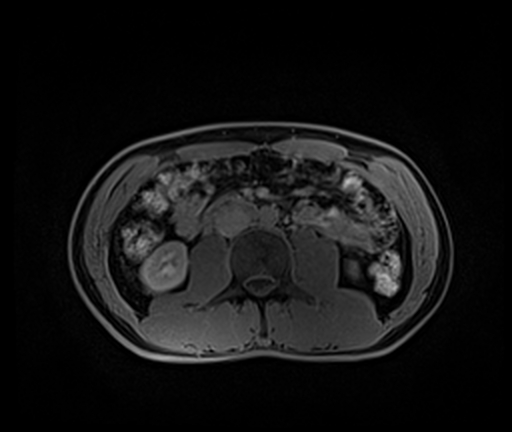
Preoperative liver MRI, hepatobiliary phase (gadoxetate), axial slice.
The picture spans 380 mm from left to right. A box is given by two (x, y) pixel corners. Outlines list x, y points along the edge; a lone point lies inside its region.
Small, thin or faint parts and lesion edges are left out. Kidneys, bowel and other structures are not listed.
{"right back muscle group (paraspinal)": "outline (226, 304) (232, 308) (245, 308) (255, 304) (259, 312) (257, 331) (239, 351) (172, 349) (169, 345) (160, 345) (150, 339) (140, 327) (144, 316) (162, 312) (211, 312)", "left back muscle group (paraspinal)": "outline (292, 298) (303, 298) (305, 305) (310, 308) (316, 304) (327, 304) (344, 314) (367, 314) (381, 322) (381, 333) (367, 345) (351, 347) (312, 345) (305, 349) (292, 349) (274, 343) (266, 335) (268, 306) (291, 306)"}